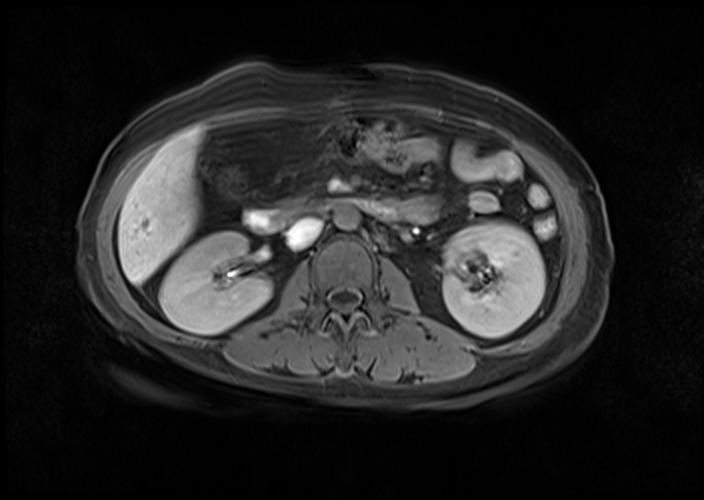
Gadoxetic acid (Gd-EOB-DTPA) enhanced liver MRI, hepatobiliary phase, axial slice.
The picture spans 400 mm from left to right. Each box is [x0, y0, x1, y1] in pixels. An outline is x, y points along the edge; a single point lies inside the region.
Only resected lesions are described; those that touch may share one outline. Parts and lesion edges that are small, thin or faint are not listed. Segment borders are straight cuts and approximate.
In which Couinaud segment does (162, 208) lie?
Segment V.
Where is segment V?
Outline 196,124 199,135 195,179 199,213 195,225 181,247 159,269 141,283 128,281 118,249 118,216 122,204 156,152 172,136.
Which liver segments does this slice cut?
Segment V.